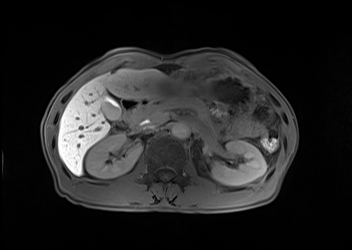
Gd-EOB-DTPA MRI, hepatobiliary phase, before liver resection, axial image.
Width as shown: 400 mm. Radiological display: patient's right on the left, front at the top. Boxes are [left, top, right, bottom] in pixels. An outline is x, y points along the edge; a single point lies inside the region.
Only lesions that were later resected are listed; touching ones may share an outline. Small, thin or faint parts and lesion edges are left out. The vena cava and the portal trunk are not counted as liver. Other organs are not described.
Liver: outline 121,68 156,69 175,79 194,84 195,91 183,97 151,100 120,97 106,89 100,101 100,111 110,128 105,136 86,150 82,158 82,175 77,176 59,156 60,119 68,103 83,85 99,75 103,75 108,71 114,73. Right paraspinal musculature: outline 119,181 142,184 147,188 152,183 159,184 161,194 158,197 152,195 152,201 148,203 131,202 130,200 119,203 103,202 86,194 80,183 88,182 91,185 107,186 110,182. The left paraspinal musculature lies at outline 176,183 182,190 192,185 208,184 219,187 224,193 250,190 252,195 245,201 232,204 180,206 174,203 173,198 168,196 169,187. Lesion: outline 164,77 174,78 177,79 180,82 179,90 177,94 173,94 168,97 164,97 158,93 156,89 156,85 158,81, longest diameter 29 mm here, hypointense to the surrounding liver.